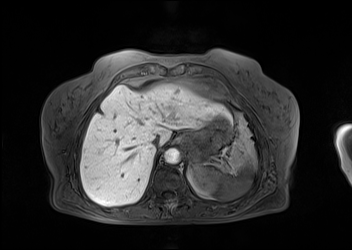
Liver MRI in the hepatobiliary phase after gadoxetic acid, axial image.
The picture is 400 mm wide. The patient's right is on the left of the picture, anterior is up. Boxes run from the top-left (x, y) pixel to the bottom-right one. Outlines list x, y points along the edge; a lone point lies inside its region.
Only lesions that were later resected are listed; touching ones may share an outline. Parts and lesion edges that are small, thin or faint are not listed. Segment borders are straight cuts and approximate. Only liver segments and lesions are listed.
Couinaud segment I lies at outline 162,127 163,127 166,129 168,129 170,131 171,131 171,134 170,135 170,137 168,139 167,141 166,141 161,145 159,145 160,135 157,134 157,132 158,131 158,130. Couinaud segment II: outline 160,84 176,84 187,88 208,102 223,105 232,116 232,122 231,123 224,114 218,113 212,115 196,127 170,128 166,126 163,115. Couinaud segment IV is seen at outline 117,85 123,85 132,91 139,92 144,92 156,85 159,85 162,115 165,126 155,130 138,119 132,113 121,107 112,99 107,97. Couinaud segment VII is seen at outline 150,141 153,141 155,152 152,157 152,165 147,184 143,193 136,201 117,205 104,205 95,201 87,194 81,179 81,165. Couinaud segment VIII lies at outline 105,97 112,100 121,108 136,117 138,120 157,131 156,134 152,140 80,165 83,141 88,124 96,113 104,114 104,112 100,108 100,103.
This slice passes through no resected lesion.